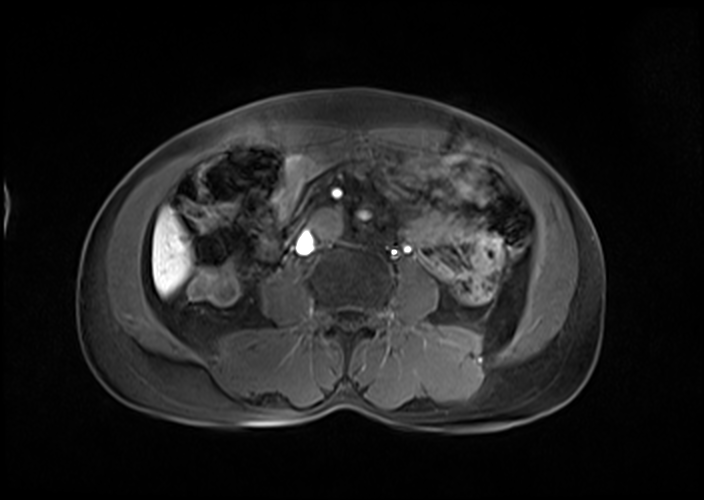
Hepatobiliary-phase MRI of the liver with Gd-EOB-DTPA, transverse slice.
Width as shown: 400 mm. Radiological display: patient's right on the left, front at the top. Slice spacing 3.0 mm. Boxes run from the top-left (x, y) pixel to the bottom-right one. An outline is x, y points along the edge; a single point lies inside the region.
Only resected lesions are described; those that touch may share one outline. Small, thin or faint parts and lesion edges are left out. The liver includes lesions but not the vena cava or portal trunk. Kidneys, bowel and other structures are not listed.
{"liver": "outline 162,204 169,204 171,211 179,216 189,250 187,277 169,295 160,295 152,261 154,228"}
No lesion that was later resected is cut by this slice.